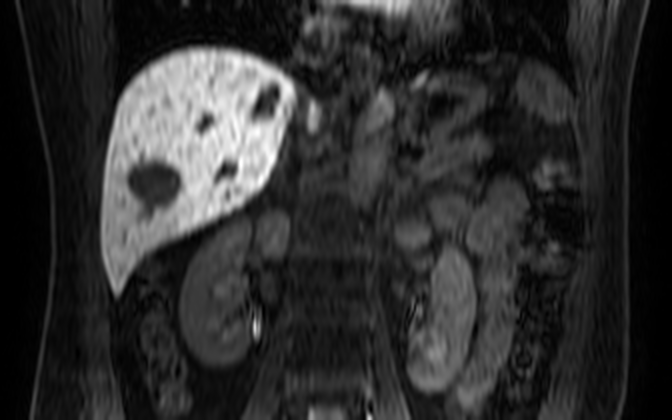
Gadoxetic acid (Gd-EOB-DTPA) enhanced liver MRI, hepatobiliary phase, coronal reformatted image.
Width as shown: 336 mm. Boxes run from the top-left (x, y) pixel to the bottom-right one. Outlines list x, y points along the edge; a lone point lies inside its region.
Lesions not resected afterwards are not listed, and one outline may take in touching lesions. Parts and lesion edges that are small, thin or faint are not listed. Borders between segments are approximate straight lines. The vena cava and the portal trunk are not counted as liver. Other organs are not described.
The liver is seen at (102, 44) to (291, 291) and (306, 96) to (321, 135). Spleen: (518, 68) to (567, 119). The lesion lies at (126, 164) to (181, 207), in Couinaud segment V, 28 mm across on this slice, hypointense to the surrounding liver.